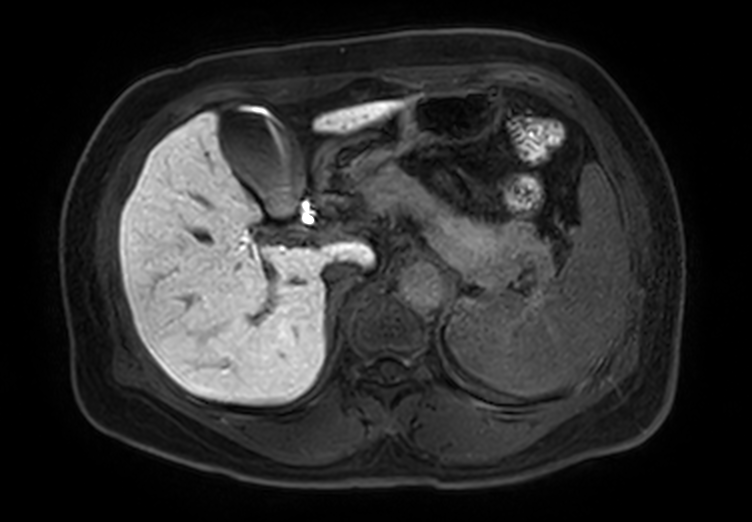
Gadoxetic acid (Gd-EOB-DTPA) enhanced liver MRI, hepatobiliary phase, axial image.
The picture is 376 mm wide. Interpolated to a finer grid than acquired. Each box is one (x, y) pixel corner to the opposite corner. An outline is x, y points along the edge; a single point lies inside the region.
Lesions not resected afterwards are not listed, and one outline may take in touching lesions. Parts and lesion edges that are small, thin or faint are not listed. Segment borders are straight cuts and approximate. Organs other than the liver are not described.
Segment I occupies (324, 242) to (373, 265). Segment III occupies (314, 102) to (395, 131). Segment V: outline 200,114 215,118 221,155 245,195 259,208 259,217 247,226 247,249 260,256 266,248 278,246 288,250 319,250 327,258 319,272 321,281 122,271 120,220 144,164 166,136. Segment VI lies at (122, 272) to (323, 403).
No lesion that was later resected is cut by this slice.